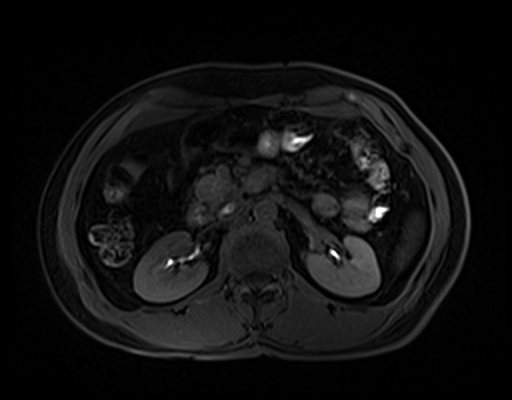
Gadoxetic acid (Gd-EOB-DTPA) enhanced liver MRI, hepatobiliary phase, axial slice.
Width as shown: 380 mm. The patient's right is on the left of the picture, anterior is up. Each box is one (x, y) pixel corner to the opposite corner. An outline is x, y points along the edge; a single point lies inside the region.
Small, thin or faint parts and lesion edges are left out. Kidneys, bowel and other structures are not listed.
The spleen is seen at (394, 216) to (421, 267). The right paraspinal muscle group (erector spinae) is seen at (130, 298) to (255, 347). The left paraspinal muscle group (erector spinae) is seen at (264, 290) to (381, 349).